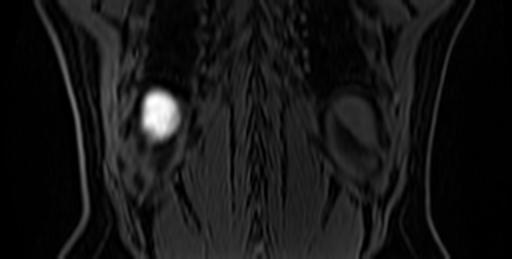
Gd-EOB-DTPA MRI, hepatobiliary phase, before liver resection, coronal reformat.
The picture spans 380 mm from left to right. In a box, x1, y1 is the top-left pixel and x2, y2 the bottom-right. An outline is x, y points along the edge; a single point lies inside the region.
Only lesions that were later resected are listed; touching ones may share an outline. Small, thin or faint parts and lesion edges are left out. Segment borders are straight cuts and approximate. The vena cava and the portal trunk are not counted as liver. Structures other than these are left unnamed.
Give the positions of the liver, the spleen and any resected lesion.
The liver lies at outline 153,93 168,97 173,106 173,124 166,133 153,133 144,124 146,102. The spleen is seen at outline 341,105 360,105 362,113 371,114 367,124 350,124 348,120 342,120 340,116.
This slice passes through no resected lesion.